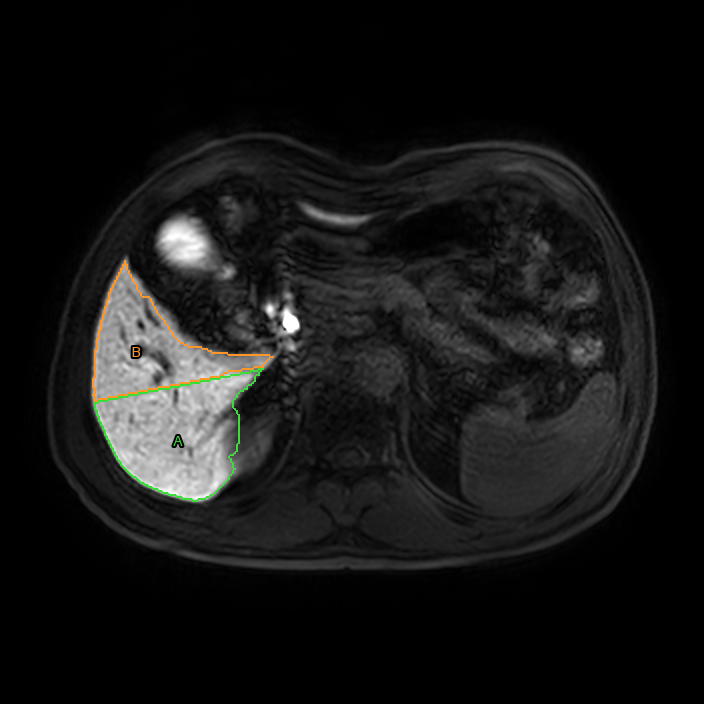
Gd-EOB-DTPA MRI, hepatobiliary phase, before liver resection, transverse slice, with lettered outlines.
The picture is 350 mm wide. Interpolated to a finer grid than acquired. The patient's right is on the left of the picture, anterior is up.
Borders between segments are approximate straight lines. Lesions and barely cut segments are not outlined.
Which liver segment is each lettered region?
A: Couinaud segment VI
B: Couinaud segment V